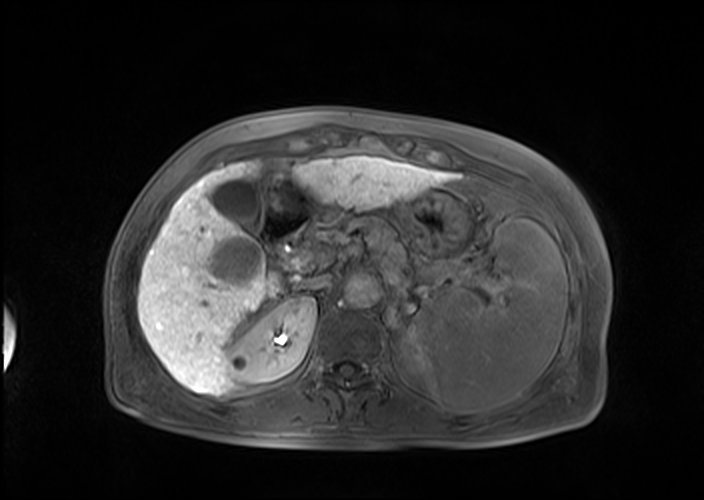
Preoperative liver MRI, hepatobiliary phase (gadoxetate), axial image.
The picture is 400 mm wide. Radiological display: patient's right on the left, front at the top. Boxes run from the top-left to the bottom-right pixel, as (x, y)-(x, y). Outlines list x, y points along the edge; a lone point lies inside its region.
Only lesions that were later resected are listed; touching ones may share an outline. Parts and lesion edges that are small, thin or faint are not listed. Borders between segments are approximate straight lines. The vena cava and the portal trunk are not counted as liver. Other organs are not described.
{"liver": "(138, 162)-(265, 395) and (294, 156)-(459, 211)", "spleen": "(414, 220)-(565, 411)", "right back muscle group (paraspinal)": "(291, 406)", "left back muscle group (paraspinal)": "(404, 413)", "focal liver lesion": "(208, 236)-(263, 283); in segment 5; longest diameter 32 mm here; darker than the surrounding parenchyma"}